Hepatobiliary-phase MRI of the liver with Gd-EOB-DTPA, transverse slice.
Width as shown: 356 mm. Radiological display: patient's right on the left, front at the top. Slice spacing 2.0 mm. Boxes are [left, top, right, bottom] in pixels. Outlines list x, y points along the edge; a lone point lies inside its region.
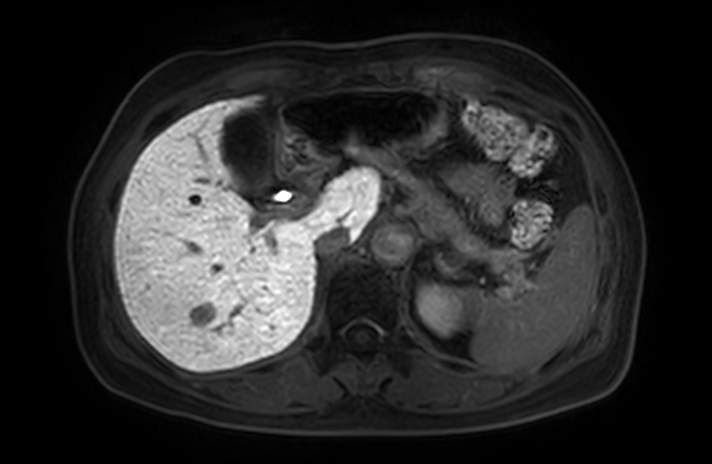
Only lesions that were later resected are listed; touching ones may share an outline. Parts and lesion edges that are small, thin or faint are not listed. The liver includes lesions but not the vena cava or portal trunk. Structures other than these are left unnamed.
Findings:
- Liver: outline 228,100 251,100 223,118 217,147 231,187 251,210 249,225 254,230 307,218 328,184 354,168 377,174 379,199 357,237 338,225 313,240 311,309 285,347 233,367 188,369 158,351 126,309 116,269 116,224 132,168 150,142 188,114
- Spleen: outline 578,208 591,214 591,235 595,236 593,281 583,311 571,331 541,361 515,371 488,369 472,353 472,296 505,296 514,290 531,288 554,253 562,224
- Hepatic lesion: outline 202,302 211,302 215,310 215,317 203,327 198,327 188,319 188,310; 14 mm across on this slice; hypointense relative to the liver